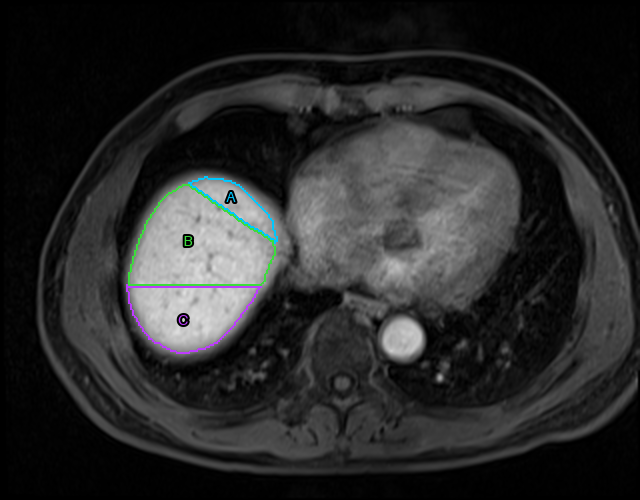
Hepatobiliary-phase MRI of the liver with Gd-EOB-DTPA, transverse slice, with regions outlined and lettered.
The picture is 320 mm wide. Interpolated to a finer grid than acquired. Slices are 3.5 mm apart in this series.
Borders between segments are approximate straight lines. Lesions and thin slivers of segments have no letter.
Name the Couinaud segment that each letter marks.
A: Couinaud segment IV
B: Couinaud segment VIII
C: Couinaud segment VII